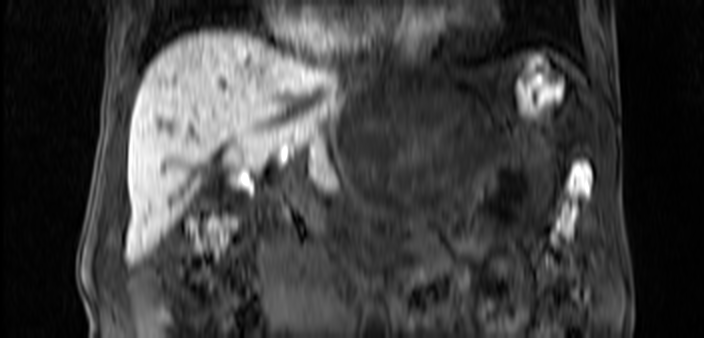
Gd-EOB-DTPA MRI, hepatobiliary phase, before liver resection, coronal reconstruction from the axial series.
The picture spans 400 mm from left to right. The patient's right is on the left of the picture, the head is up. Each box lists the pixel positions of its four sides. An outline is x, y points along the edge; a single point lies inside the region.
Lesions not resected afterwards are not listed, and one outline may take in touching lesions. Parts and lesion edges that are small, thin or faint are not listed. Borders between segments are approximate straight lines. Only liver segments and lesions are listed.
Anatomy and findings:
- Segment I: outline (313, 137) (325, 138) (329, 162) (333, 164) (339, 180) (338, 189) (319, 189) (316, 184) (310, 183) (306, 172) (308, 162) (306, 143) (310, 143)
- Segment II: outline (326, 74) (337, 80) (336, 89) (365, 74) (444, 74) (451, 90) (474, 95) (489, 116) (499, 117) (487, 125) (499, 138) (501, 157) (331, 158) (326, 138) (318, 136) (330, 130) (322, 115)
- Segment III: outline (333, 158) (501, 158) (501, 162) (487, 170) (480, 184) (467, 184) (461, 189) (458, 200) (427, 200) (424, 205) (411, 205) (408, 210) (373, 210) (370, 205) (353, 205) (346, 199) (348, 191) (338, 178)
- Segment IV: outline (269, 47) (283, 58) (298, 58) (307, 69) (325, 74) (325, 104) (317, 136) (304, 147) (281, 147) (261, 163) (254, 157) (254, 149) (262, 130) (260, 101) (264, 85) (268, 83) (266, 48)
- Segment V: outline (126, 169) (247, 169) (247, 172) (207, 173) (199, 180) (197, 194) (185, 215) (177, 217) (167, 236) (153, 252) (145, 254) (142, 263) (133, 263) (129, 268) (124, 262) (124, 233) (130, 225)
- Segment VIII: outline (199, 26) (248, 32) (269, 43) (265, 48) (267, 83) (259, 101) (261, 130) (253, 149) (259, 162) (252, 168) (126, 168) (128, 122) (144, 70) (175, 37) (196, 32)
- Lesion: outline (365, 74) (444, 74) (451, 90) (474, 95) (489, 116) (499, 117) (487, 122) (501, 143) (500, 152) (489, 154) (487, 172) (442, 200) (351, 200) (330, 133) (346, 101) (364, 88) (356, 80); lying in segment II, extending into segment III; longest diameter 98 mm here; hypointense to the surrounding liver